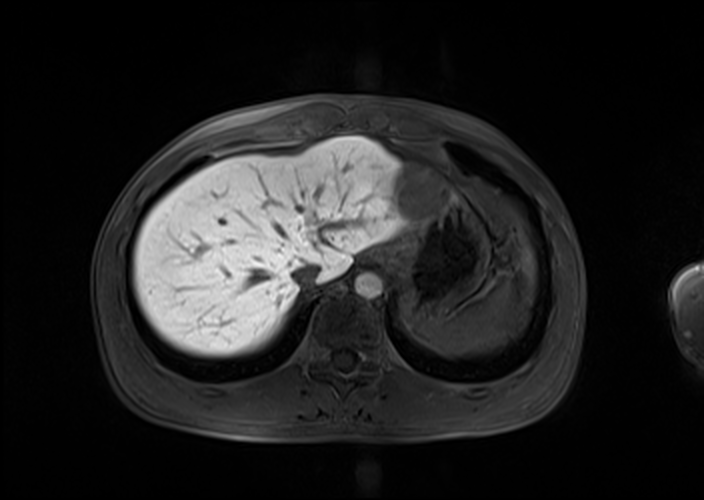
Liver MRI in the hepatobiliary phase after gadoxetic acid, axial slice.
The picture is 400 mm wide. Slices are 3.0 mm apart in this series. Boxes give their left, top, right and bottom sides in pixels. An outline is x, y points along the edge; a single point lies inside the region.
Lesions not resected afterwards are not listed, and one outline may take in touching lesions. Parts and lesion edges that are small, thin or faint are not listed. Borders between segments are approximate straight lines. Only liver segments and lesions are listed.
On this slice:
- Segment I (caudate lobe): left=306, top=244, right=353, bottom=285
- Segment II (left lateral section, superior): left=324, top=136, right=449, bottom=253
- Segment IV (left medial section): outline (326, 138) (323, 243) (310, 247) (304, 255) (216, 162) (244, 154) (293, 154)
- Segment VII (right posterior section, superior): left=134, top=276, right=299, bottom=357
- Segment VIII (right anterior section, superior): outline (214, 162) (305, 256) (307, 265) (292, 271) (291, 275) (279, 277) (134, 281) (134, 242) (148, 208) (180, 180)
- Focal liver lesion: left=392, top=162, right=449, bottom=219; in segment II; 35 mm across on this slice; hypointense relative to the liver